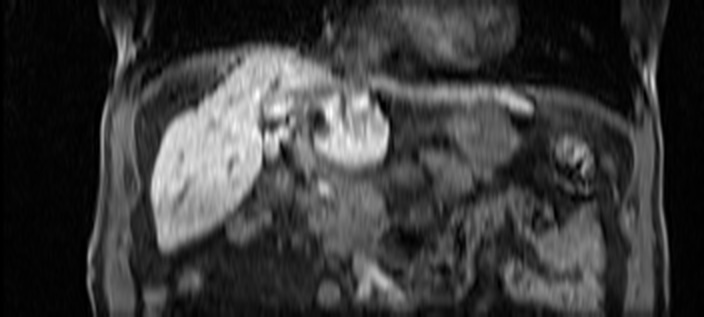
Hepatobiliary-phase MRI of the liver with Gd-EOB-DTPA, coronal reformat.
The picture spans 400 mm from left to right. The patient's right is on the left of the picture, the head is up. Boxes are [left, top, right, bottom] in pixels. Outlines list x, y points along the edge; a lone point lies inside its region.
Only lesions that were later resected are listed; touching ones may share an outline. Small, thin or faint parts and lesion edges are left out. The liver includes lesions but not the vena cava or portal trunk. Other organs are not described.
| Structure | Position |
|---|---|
| liver | outline 254,48 283,48 304,63 318,63 343,85 342,105 349,90 367,85 369,99 389,128 383,157 358,168 320,157 314,138 328,132 330,122 322,105 299,99 284,115 263,115 257,122 261,162 237,204 198,237 163,253 152,175 168,128 212,95 and outline 432,85 507,85 509,93 522,95 529,101 531,109 528,115 523,115 520,110 507,105 504,99 428,99 420,91 430,90 |
No lesion that was later resected is cut by this slice.